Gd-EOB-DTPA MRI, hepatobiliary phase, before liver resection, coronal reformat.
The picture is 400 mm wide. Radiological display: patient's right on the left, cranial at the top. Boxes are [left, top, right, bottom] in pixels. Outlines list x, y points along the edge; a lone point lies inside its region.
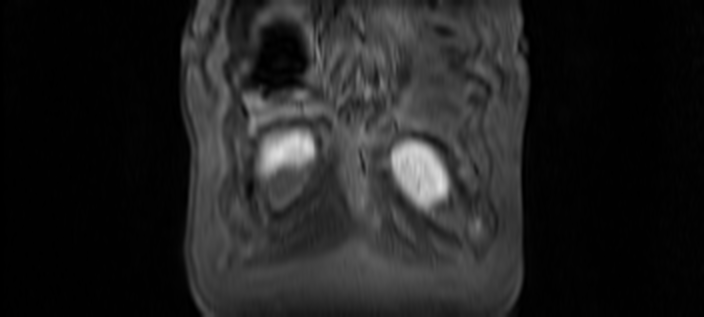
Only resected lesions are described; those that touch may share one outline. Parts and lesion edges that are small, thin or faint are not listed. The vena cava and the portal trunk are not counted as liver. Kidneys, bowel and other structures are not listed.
{"liver": "[258, 127, 315, 179] and [392, 143, 447, 205]"}
No resected lesion lies on this slice.